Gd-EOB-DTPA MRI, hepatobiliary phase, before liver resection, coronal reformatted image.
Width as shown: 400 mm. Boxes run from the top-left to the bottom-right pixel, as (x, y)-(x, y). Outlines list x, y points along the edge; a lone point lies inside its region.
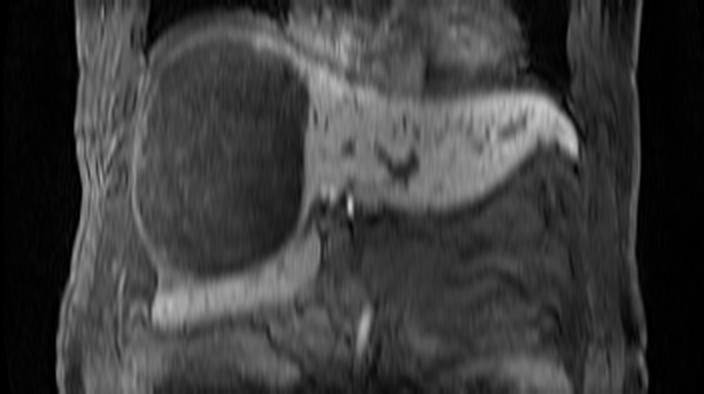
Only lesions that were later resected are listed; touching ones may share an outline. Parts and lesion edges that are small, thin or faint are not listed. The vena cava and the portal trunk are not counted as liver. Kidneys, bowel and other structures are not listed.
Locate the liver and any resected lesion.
The liver is seen at outline (217, 6) (264, 12) (291, 49) (365, 92) (544, 92) (575, 124) (577, 158) (537, 134) (525, 164) (474, 208) (426, 214) (317, 190) (307, 220) (319, 229) (319, 263) (304, 294) (256, 313) (205, 313) (186, 331) (153, 325) (158, 272) (132, 213) (134, 124) (156, 38). The liver lesion occupies (134, 37)-(311, 288), measuring 151 mm on this slice, hypointense to the surrounding liver.